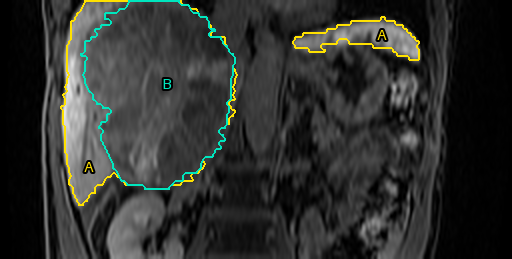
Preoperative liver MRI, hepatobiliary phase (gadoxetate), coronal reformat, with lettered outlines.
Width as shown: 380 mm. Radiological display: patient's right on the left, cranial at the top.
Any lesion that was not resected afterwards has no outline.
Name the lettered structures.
A: liver
B: focal liver lesion (later resected)